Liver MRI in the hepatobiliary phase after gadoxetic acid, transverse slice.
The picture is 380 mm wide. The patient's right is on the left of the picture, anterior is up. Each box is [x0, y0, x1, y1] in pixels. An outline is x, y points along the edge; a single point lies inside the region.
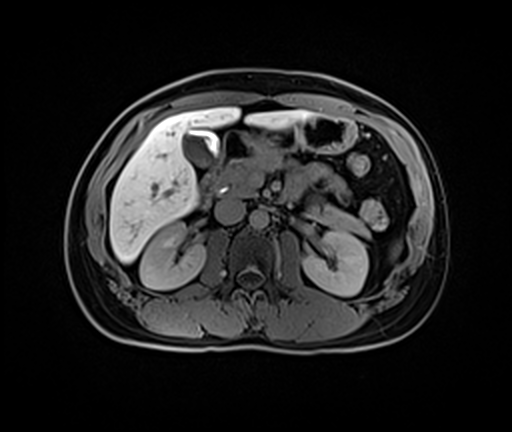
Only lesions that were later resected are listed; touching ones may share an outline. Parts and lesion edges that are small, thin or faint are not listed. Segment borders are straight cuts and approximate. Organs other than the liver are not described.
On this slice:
- Couinaud segment III: outline 276,110 305,110 309,112 309,117 279,129 254,125 246,121 246,116 250,114 275,112
- Couinaud segment IV: outline 212,108 237,108 239,117 229,123 222,123 213,127 209,125 190,125 184,117 184,114 188,112 211,110
- Couinaud segment V: outline 180,114 183,114 189,124 181,136 181,149 195,174 195,193 120,183 118,178 122,170 144,143 148,134 160,122
- Couinaud segment VI: outline 118,182 138,188 177,190 195,194 195,205 187,213 160,225 131,261 122,261 116,255 110,239 110,204